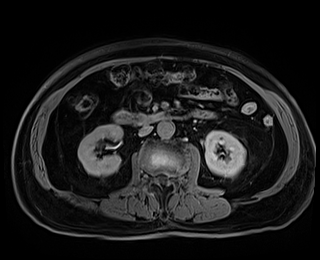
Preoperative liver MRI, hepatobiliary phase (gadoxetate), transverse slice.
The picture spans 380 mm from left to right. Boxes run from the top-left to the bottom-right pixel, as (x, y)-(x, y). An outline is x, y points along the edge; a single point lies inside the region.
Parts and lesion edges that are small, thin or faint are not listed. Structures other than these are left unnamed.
Located structures:
- Right paraspinal muscle group (erector spinae): outline (143, 191) (152, 193) (154, 200) (158, 203) (158, 210) (152, 216) (151, 219) (145, 219) (136, 216) (134, 217) (133, 220) (121, 219) (107, 215) (99, 208) (99, 204) (104, 200) (133, 198) (138, 201)
- Left paraspinal muscle group (erector spinae): outline (181, 190) (187, 195) (199, 195) (206, 198) (222, 198) (230, 206) (230, 211) (226, 216) (203, 223) (194, 222) (193, 217) (185, 220) (174, 218) (168, 209) (168, 204) (172, 197) (176, 194) (180, 194)